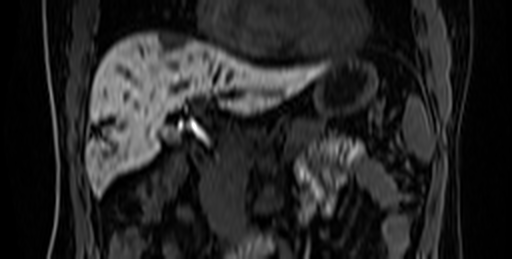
Gd-EOB-DTPA MRI, hepatobiliary phase, before liver resection, coronal reformat.
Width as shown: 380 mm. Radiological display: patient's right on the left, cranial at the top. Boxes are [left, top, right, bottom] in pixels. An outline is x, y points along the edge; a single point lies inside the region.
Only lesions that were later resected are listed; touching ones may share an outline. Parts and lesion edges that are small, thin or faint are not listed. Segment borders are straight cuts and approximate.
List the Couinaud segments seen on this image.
Segments 2, 3, 4, 5 and 8.
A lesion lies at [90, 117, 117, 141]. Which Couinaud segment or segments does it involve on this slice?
Segment 5.
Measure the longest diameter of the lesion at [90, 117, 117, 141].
About 24 mm.
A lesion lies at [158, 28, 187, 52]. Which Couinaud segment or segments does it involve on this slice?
Segment 8 with extension into segment 4.
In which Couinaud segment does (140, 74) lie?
Segment 8.
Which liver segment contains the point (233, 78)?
Segment 2.